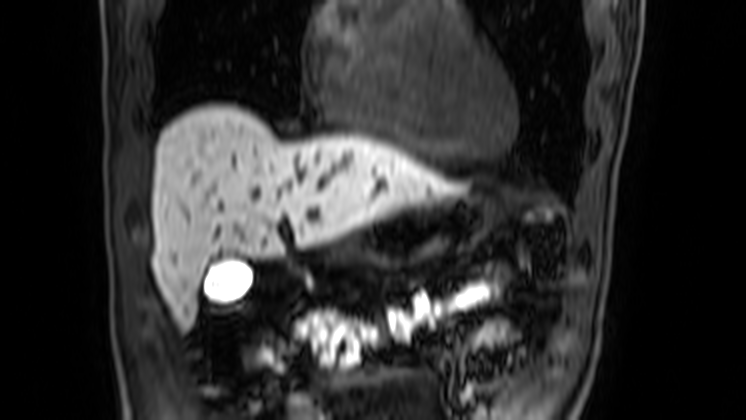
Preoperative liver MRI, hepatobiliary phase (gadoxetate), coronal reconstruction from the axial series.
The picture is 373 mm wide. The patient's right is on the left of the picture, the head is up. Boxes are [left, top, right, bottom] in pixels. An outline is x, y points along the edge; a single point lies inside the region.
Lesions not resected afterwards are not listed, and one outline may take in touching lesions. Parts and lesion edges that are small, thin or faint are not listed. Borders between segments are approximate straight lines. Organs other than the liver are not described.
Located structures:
- Couinaud segment II: outline 329,132 372,132 383,140 394,140 429,172 473,186 302,187 304,140
- Couinaud segment III: outline 302,188 465,188 467,194 423,199 424,207 401,207 394,219 385,219 372,227 357,227 310,247 299,247 294,242 292,220 304,194
- Couinaud segment IV: outline 205,104 246,108 269,125 269,136 303,140 303,194 279,229 285,254 278,259 246,251 207,257 195,322 181,335 160,298 168,205 158,129
- Couinaud segment V: outline 152,212 165,212 165,234 159,237 159,291 152,274
- Couinaud segment VIII: outline 157,132 155,158 159,161 159,170 157,174 159,177 159,190 163,193 163,202 167,205 165,211 152,211 154,202 152,141